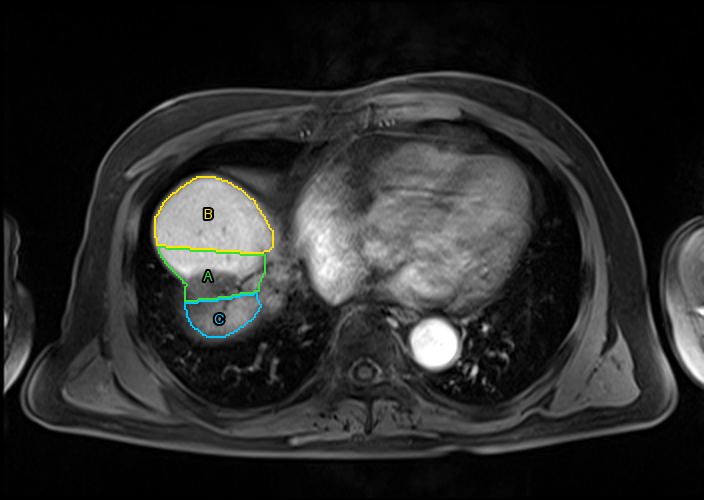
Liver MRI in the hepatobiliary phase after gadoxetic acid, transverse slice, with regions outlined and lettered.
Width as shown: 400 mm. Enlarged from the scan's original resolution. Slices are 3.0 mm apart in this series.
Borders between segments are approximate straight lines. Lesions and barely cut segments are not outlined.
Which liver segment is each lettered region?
A: segment 8
B: segment 4
C: segment 7